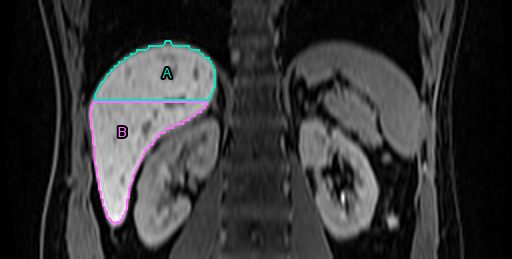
Gd-EOB-DTPA MRI, hepatobiliary phase, before liver resection, coronal reformatted image, with lettered outlines.
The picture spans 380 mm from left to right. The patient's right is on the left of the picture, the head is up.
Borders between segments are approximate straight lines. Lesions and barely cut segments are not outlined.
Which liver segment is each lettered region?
A: Couinaud segment VII
B: Couinaud segment VI